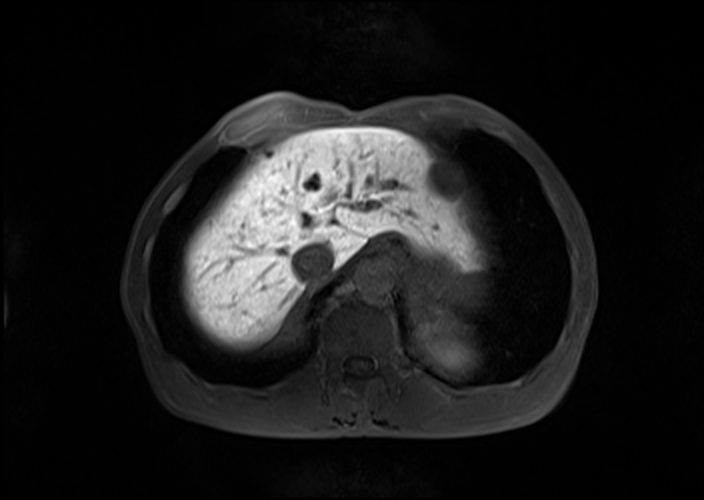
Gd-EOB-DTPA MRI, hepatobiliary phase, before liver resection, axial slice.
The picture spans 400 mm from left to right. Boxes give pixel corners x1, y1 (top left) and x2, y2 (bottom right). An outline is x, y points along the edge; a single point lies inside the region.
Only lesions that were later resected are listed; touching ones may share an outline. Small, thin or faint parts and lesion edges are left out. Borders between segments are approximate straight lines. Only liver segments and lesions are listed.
{"segment I": "outline 332,222 341,222 344,228 360,236 369,236 367,243 337,269 334,267 334,250 318,239 318,232", "segment II": "x1=346 y1=124 x2=483 y2=271", "segment IV": "outline 324,126 355,126 355,135 345,227 341,221 332,221 324,225 316,237 260,158 275,150 282,140", "segment VII": "x1=186 y1=248 x2=303 y2=349", "segment VIII": "outline 256,160 261,160 317,241 306,243 297,253 188,249 198,224 234,180", "hepatic lesion": "x1=422 y1=158 x2=465 y2=201; located in segment II; 26 mm across on this slice; darker than the surrounding parenchyma"}